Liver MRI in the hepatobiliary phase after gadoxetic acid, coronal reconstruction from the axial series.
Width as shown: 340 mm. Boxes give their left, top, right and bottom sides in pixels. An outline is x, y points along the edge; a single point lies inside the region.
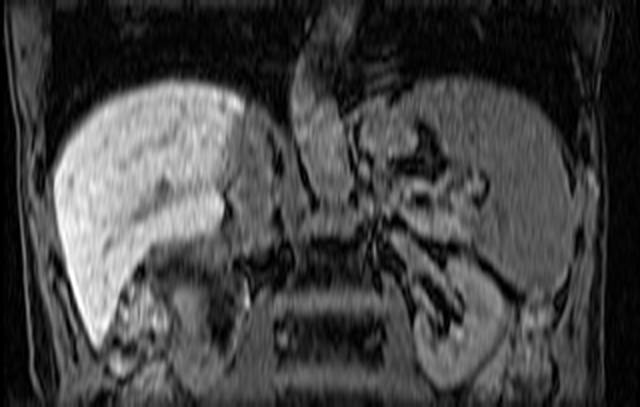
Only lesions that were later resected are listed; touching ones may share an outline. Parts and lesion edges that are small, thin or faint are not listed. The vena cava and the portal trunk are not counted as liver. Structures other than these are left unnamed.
Located structures:
- Liver: left=54, top=85, right=235, bottom=349
- Spleen: outline (429, 85) (512, 90) (541, 114) (561, 159) (567, 213) (575, 216) (558, 287) (511, 282) (508, 267) (488, 252) (504, 219) (494, 207) (496, 182) (480, 163) (455, 163) (444, 151) (450, 142) (422, 111)